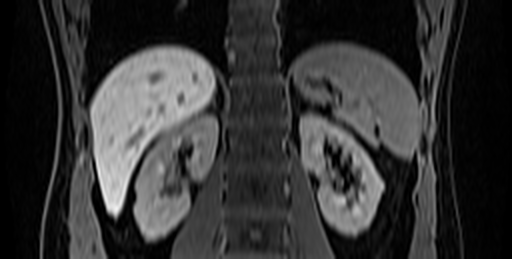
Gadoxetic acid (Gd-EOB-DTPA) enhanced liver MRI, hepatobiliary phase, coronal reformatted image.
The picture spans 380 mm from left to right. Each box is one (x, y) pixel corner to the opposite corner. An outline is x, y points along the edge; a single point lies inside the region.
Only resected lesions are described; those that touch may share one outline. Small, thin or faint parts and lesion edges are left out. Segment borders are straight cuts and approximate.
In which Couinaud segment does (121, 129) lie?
Couinaud segment VI.
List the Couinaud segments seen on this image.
Couinaud segments VI and VII.